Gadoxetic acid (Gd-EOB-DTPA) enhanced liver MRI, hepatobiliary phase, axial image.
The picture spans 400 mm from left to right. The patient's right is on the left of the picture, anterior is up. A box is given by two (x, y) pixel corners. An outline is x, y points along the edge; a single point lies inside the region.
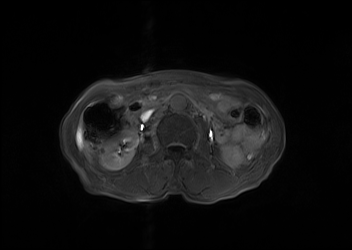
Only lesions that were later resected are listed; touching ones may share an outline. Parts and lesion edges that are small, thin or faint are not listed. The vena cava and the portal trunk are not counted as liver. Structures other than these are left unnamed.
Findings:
- Liver: outline (79, 127) (81, 128) (81, 135) (82, 136) (82, 147) (81, 148) (81, 150) (78, 147) (77, 143) (76, 142) (76, 131)
- Right paraspinal musculature: (151, 180)
- Left paraspinal musculature: outline (198, 159) (212, 164) (214, 170) (236, 177) (236, 182) (224, 190) (211, 194) (190, 190) (180, 177) (180, 170) (184, 165) (189, 168) (196, 167) (199, 164)